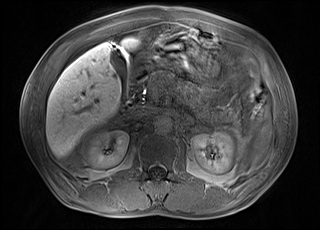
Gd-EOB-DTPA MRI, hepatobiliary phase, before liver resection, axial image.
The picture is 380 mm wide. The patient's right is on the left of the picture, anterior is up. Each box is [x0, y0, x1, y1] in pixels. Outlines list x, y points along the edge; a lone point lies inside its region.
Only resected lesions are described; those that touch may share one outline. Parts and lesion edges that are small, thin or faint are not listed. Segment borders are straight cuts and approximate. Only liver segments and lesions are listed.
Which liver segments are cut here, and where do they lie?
Segment IV lies at (130, 43). Segment V is seen at outline 103,43 107,43 109,46 109,62 119,79 120,93 116,104 54,87 62,73 72,63 89,50. Segment VI: outline 53,88 115,105 114,111 109,116 103,121 84,131 70,150 61,156 57,156 54,153 46,134 47,105.
No lesion that was later resected is cut by this slice.